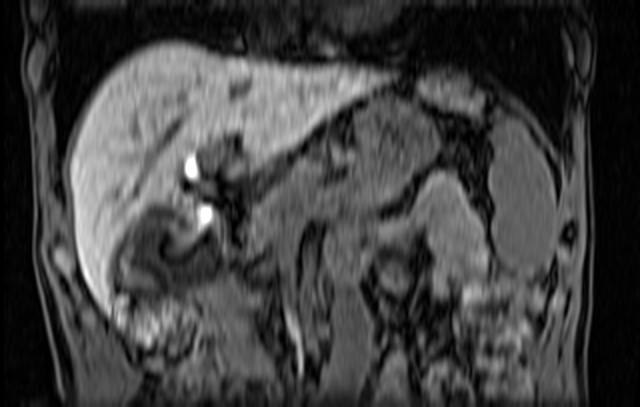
Hepatobiliary-phase MRI of the liver with Gd-EOB-DTPA, coronal reformatted image.
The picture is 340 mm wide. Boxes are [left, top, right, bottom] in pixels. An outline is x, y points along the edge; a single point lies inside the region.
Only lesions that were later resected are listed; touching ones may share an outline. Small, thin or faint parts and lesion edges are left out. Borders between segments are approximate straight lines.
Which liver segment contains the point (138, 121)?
Segment VIII.
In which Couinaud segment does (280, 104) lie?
Segment II.
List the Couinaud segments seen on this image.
Segments II, III, IV, V and VIII.
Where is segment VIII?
Outline 165,40 182,40 185,45 193,46 193,100 185,108 189,114 185,145 175,169 69,169 80,125 108,74 128,57 142,51 145,45 162,45.
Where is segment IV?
Outline 195,45 200,45 211,57 233,57 235,62 249,63 247,83 241,91 241,122 230,163 178,163 186,145 190,117 186,108 194,100 192,52.